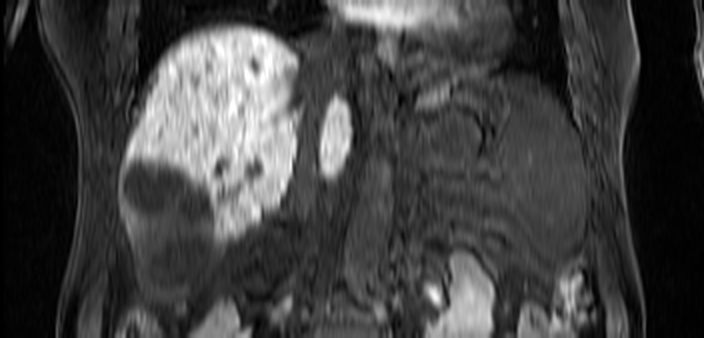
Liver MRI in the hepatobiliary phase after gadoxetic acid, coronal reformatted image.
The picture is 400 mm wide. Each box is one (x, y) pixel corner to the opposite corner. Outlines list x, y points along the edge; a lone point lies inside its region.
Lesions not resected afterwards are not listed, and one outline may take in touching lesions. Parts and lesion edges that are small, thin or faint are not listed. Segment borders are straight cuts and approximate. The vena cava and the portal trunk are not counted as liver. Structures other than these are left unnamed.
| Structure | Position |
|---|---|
| liver | outline 207,32 268,32 299,59 295,93 303,104 291,172 283,199 258,216 257,225 249,226 242,237 225,244 221,262 206,284 182,300 135,300 130,291 140,289 136,249 120,209 120,180 128,143 146,109 160,64 180,53 183,42 196,42 and outline 331,95 340,95 347,101 351,128 351,151 334,179 329,179 326,173 318,172 320,128 and point (434, 93) |
| spleen | outline 515,90 552,100 579,149 583,209 573,252 566,258 541,258 542,249 502,199 500,159 518,98 |
| lesion | outline 129,158 178,164 189,170 195,185 209,191 213,236 223,244 223,257 206,284 183,286 186,295 136,299 136,260 154,233 152,223 135,216 122,199 122,170; located in segment VI with extension into segment V; longest diameter 84 mm here; hypointense relative to the liver |